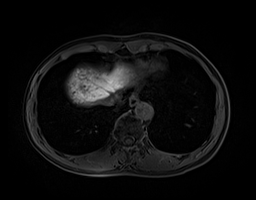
Gadoxetic acid (Gd-EOB-DTPA) enhanced liver MRI, hepatobiliary phase: 6 axial slices through the liver, ordered from head to feet.
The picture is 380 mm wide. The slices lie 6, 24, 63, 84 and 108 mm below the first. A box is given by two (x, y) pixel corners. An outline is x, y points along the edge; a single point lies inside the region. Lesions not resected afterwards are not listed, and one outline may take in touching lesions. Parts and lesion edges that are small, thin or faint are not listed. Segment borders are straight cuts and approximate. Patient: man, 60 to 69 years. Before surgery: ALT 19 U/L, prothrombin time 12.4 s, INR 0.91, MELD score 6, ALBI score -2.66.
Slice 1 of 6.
Cuts Couinaud segments II, IV and VIII. Hepatic lesion at outline (79, 84) (80, 84) (81, 85) (81, 86) (82, 87) (82, 88) (83, 89) (85, 91) (85, 94) (84, 94) (83, 93) (82, 92) (81, 91) (79, 89), lying in Couinaud segment VIII, longest diameter 18 mm here, hypointense relative to the liver.
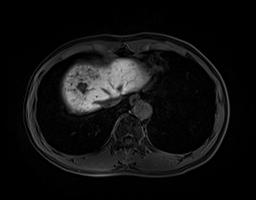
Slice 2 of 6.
Cuts Couinaud segments II, IV, VII and VIII. Hepatic lesion at (76, 82)-(86, 94), in Couinaud segment VIII, measuring 20 mm on this slice, hypointense relative to the liver.
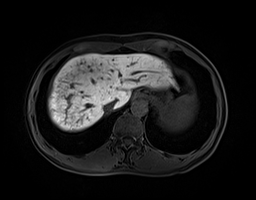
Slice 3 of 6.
Cuts Couinaud segments I, II, IV, VII and VIII.
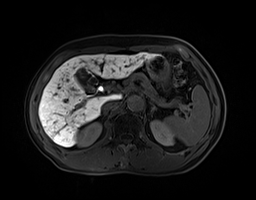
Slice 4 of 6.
Cuts Couinaud segments I, III, IV, V and VI.
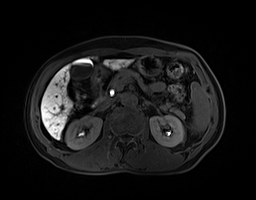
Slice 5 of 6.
Cuts Couinaud segments III, V and VI.
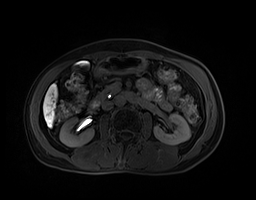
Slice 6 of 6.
Cuts the liver.
Summary: hepatic lesion in Couinaud segment VIII, up to 20 mm across; later resected. Pathology result on record: hepatic metastasis.
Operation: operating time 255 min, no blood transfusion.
Outcome: no grade B/C post-hepatectomy liver failure.